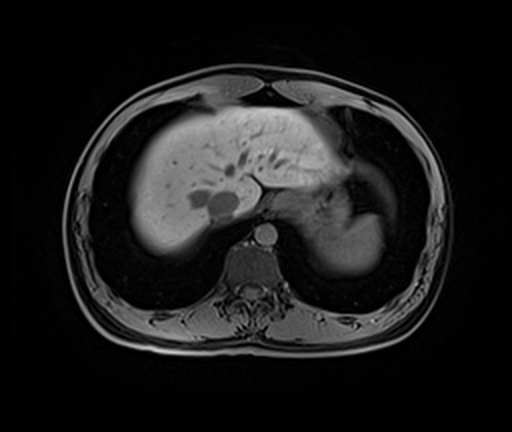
Gd-EOB-DTPA MRI, hepatobiliary phase, before liver resection, axial slice.
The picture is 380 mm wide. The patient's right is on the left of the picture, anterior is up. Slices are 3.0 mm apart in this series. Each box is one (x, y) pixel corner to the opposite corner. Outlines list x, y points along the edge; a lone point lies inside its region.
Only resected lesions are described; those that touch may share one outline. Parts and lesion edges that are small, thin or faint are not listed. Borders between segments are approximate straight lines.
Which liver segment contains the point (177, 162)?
Segment VIII.
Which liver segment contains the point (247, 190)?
Segment I.
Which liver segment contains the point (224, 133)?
Segment IV.
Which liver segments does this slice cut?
Segments I, II, IV, VII and VIII.
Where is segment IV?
Outline 230,106 251,108 245,130 245,155 241,170 243,177 233,181 214,152 188,123 188,118 192,116 215,114 218,110.